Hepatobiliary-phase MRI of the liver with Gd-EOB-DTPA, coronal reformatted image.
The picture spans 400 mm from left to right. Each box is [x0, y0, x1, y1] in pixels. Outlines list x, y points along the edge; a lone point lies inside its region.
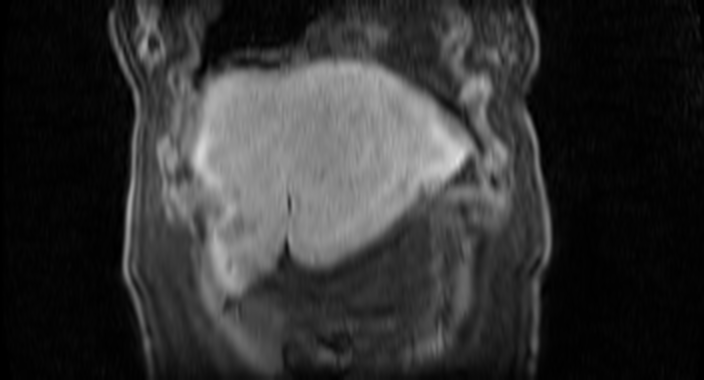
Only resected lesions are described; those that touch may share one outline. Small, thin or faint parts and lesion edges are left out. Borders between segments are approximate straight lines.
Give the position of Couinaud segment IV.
Outline 301,63 334,63 339,72 317,141 293,175 281,257 268,279 249,279 242,295 213,300 206,294 212,262 208,244 220,217 204,180 192,172 202,85 213,79 284,79 300,74.
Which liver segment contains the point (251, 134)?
Couinaud segment IV.
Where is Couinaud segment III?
Outline 303,158 462,158 463,162 446,184 427,194 411,215 387,236 381,236 378,242 363,247 360,252 353,252 350,258 344,258 332,268 305,268 292,257 288,241 290,191.
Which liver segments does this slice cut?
Couinaud segments II, III and IV.